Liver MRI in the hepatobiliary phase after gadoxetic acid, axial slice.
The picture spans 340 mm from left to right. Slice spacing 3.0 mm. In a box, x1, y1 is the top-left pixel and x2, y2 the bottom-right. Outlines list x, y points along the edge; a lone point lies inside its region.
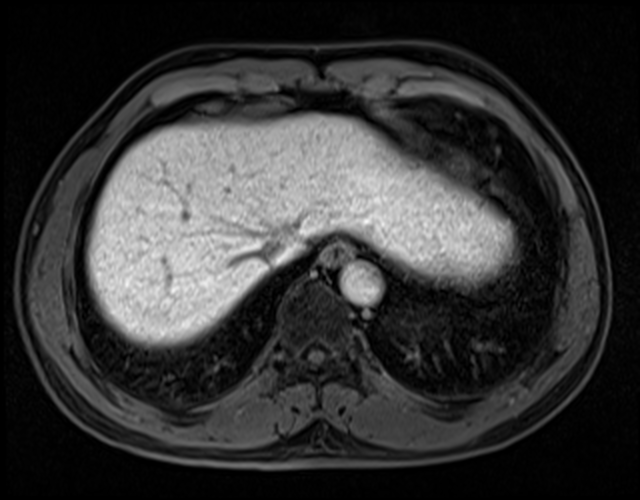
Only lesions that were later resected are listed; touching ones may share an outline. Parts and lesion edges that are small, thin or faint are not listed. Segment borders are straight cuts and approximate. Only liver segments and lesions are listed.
{"segment 1": "outline 284,234 295,234 303,238 303,249 291,259 276,263 282,249 282,236", "segment 2": "outline 308,114 355,120 406,162 469,194 480,206 507,222 511,230 509,257 493,273 462,281 416,269 349,229 300,237 302,130 304,116", "segment 4": "outline 294,116 303,116 297,235 268,231 227,199 138,145 146,136 178,124 259,124", "segment 7": "outline 242,256 259,258 265,266 263,273 209,327 173,343 146,343 126,335 102,309 90,277 92,266", "segment 8": "outline 136,144 271,232 261,247 253,255 241,257 90,267 88,246 98,202 114,168"}
No lesion that was later resected is cut by this slice.